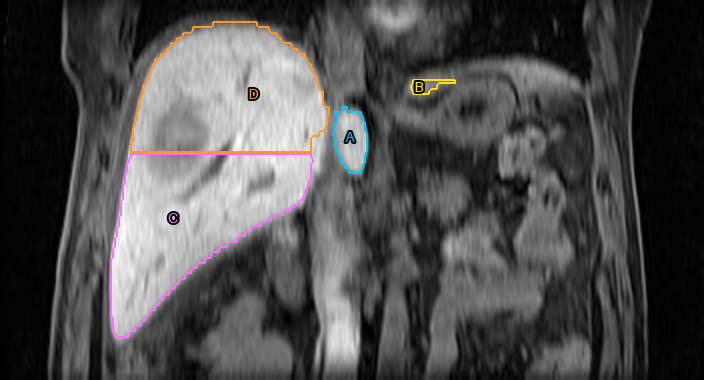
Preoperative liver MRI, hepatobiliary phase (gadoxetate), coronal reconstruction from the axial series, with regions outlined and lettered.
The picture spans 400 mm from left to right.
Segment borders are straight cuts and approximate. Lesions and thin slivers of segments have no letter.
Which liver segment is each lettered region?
A: S1
B: S2
C: S5
D: S8